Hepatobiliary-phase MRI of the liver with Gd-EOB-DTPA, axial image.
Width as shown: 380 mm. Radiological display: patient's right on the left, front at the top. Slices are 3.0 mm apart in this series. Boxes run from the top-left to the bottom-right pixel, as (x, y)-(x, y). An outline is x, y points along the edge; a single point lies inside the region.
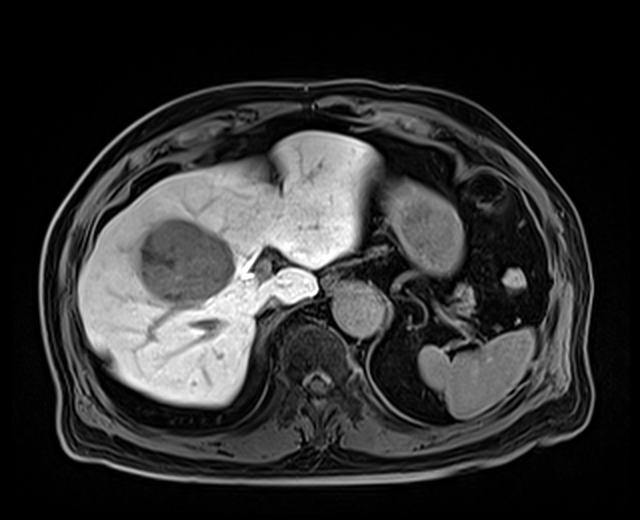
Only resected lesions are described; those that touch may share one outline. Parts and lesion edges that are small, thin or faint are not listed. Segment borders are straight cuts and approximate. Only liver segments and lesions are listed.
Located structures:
- Couinaud segment I: (258, 268)-(319, 303)
- Couinaud segment III: (268, 130)-(381, 269)
- Couinaud segment IV: outline (254, 156) (267, 166) (269, 177) (275, 180) (275, 191) (267, 216) (271, 245) (259, 254) (253, 265) (248, 265) (226, 249) (156, 182) (182, 172) (233, 164)
- Couinaud segment VII: (84, 314)-(255, 405)
- Couinaud segment VIII: outline (154, 182) (215, 236) (226, 250) (249, 266) (253, 277) (257, 278) (259, 295) (262, 298) (269, 296) (259, 309) (253, 313) (217, 317) (82, 323) (78, 309) (78, 276) (100, 230) (122, 206) (137, 198)
- Liver lesion: (140, 218)-(237, 307); in Couinaud segment VIII; measuring 60 mm on this slice; darker than the surrounding parenchyma